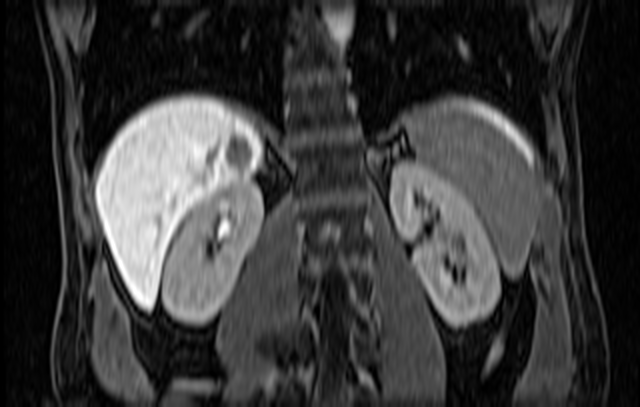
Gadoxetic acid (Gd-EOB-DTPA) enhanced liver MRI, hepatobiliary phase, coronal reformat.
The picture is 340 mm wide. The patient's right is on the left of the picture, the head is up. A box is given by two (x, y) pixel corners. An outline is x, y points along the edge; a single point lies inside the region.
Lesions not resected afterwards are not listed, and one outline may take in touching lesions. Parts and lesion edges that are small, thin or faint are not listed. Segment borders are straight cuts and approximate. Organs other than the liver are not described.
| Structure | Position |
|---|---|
| S2 | (488, 112) |
| S6 | outline (105, 164) (255, 164) (247, 179) (241, 180) (238, 186) (220, 186) (218, 191) (211, 191) (208, 197) (185, 210) (169, 238) (157, 292) (148, 310) (130, 292) (104, 230) (96, 187) |
| S7 | outline (169, 96) (212, 96) (231, 113) (240, 113) (259, 142) (261, 151) (257, 162) (106, 163) (112, 142) (124, 125) (145, 107) (153, 102) (166, 102) |
| lesion | outline (231, 130) (242, 130) (251, 142) (253, 156) (244, 180) (233, 180) (224, 162) (226, 137); located in S7 with extension into S6; measuring 28 mm on this slice; hypointense relative to the liver |